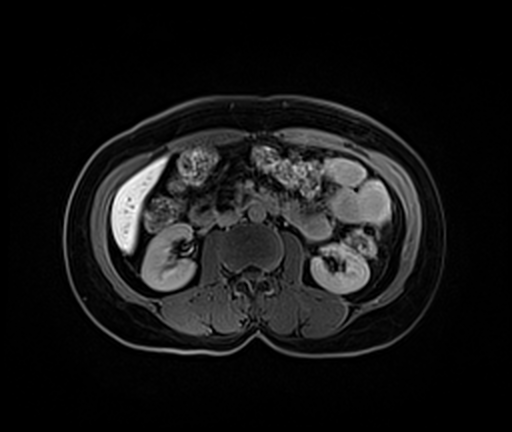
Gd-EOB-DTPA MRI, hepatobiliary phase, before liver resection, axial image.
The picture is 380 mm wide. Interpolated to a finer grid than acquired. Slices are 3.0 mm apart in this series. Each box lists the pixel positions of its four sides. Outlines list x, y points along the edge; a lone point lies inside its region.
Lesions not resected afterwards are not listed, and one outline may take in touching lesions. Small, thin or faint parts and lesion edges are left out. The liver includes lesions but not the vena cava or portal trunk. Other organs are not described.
{"liver": "outline (160, 160) (163, 160) (163, 167) (137, 208) (133, 247) (126, 251) (118, 245) (112, 231) (112, 208) (116, 194) (130, 178)", "right paraspinal muscle group": "left=164, top=292, right=249, bottom=333", "left paraspinal muscle group": "left=262, top=292, right=347, bottom=335"}